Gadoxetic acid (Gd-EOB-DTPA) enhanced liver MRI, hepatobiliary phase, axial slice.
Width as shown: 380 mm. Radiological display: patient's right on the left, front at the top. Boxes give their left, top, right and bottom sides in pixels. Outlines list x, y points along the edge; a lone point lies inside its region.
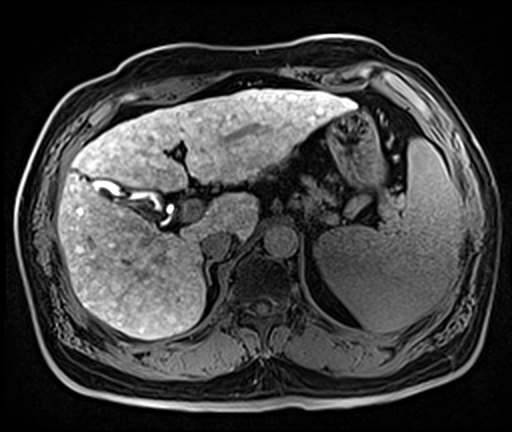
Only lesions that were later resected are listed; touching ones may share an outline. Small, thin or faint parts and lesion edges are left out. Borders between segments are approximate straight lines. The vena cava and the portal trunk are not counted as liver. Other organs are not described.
On this slice:
- Liver: outline (244, 90) (325, 92) (355, 107) (318, 123) (283, 159) (239, 181) (192, 175) (181, 139) (163, 152) (185, 172) (185, 185) (171, 191) (78, 171) (96, 194) (162, 234) (197, 224) (224, 194) (243, 192) (257, 202) (245, 239) (214, 231) (197, 242) (205, 303) (191, 327) (155, 339) (116, 329) (76, 295) (58, 233) (76, 156) (122, 122)
- Spleen: outline (412, 140) (431, 144) (453, 184) (457, 198) (455, 263) (445, 291) (429, 309) (397, 329) (380, 331) (366, 325) (322, 275) (320, 238) (338, 228) (371, 228) (384, 236) (404, 229) (410, 207) (408, 152)